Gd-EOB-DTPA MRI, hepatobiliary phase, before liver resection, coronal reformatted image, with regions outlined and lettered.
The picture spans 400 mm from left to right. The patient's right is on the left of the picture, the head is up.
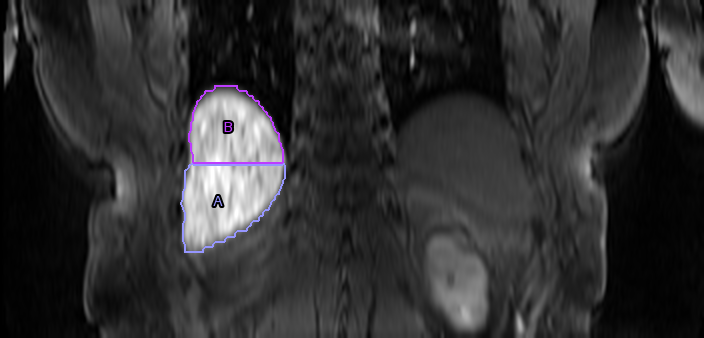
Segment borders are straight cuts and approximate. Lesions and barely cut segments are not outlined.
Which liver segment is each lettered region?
A: segment VI (right posterior section, inferior)
B: segment VII (right posterior section, superior)